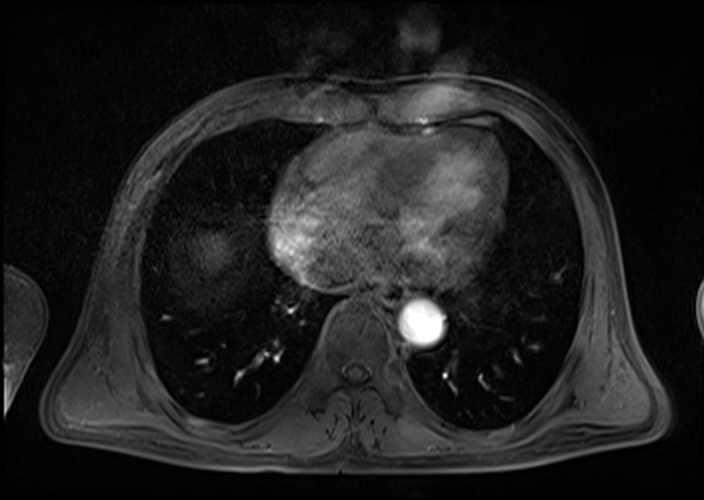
Gd-EOB-DTPA MRI, hepatobiliary phase, before liver resection, transverse slice.
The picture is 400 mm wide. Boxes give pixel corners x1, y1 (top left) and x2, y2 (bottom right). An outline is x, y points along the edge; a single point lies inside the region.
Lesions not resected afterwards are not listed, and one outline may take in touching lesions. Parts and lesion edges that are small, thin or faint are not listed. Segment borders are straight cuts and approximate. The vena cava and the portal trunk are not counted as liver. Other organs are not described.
Liver: outline 204,234 221,234 231,248 229,265 215,273 202,271 194,261 194,240.
No lesion that was later resected is cut by this slice.